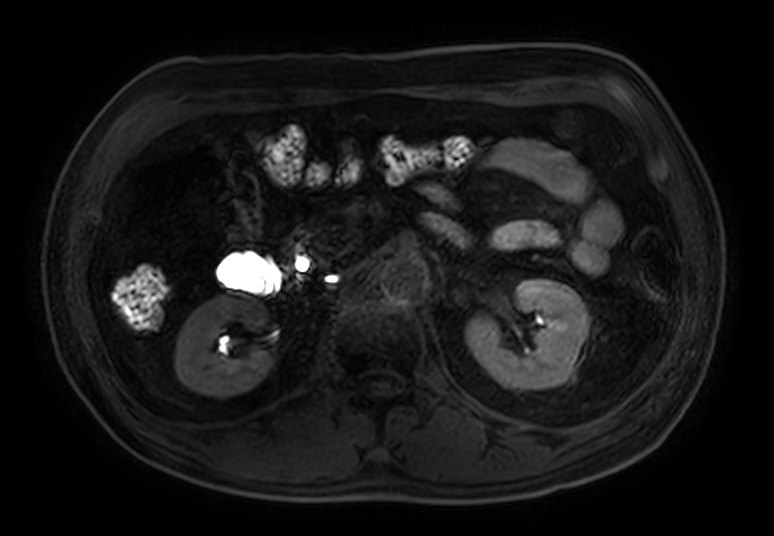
Hepatobiliary-phase MRI of the liver with Gd-EOB-DTPA, axial image.
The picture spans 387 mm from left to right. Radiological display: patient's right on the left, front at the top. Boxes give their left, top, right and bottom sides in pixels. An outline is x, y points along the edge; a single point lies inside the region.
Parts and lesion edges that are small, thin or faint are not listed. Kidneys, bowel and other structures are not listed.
The right paraspinal musculature lies at left=212, top=396, right=371, bottom=479. Left paraspinal musculature: left=386, top=390, right=553, bottom=477.